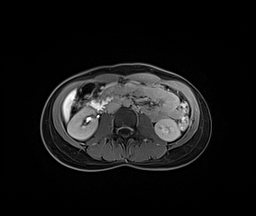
Gadoxetic acid (Gd-EOB-DTPA) enhanced liver MRI, hepatobiliary phase, transverse slice.
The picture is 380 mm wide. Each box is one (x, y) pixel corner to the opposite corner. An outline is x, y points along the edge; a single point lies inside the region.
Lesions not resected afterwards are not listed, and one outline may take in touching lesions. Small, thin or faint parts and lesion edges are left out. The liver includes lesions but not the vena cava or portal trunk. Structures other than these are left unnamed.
Liver: outline 73,91 74,91 75,92 74,93 74,96 72,99 72,102 70,105 68,119 66,120 65,119 65,117 64,116 63,104 64,103 66,98 68,96 68,95. The right paraspinal muscle group lies at (87, 141) to (123, 160). Left paraspinal muscle group: (130, 141) to (166, 161).
This slice passes through no resected lesion.